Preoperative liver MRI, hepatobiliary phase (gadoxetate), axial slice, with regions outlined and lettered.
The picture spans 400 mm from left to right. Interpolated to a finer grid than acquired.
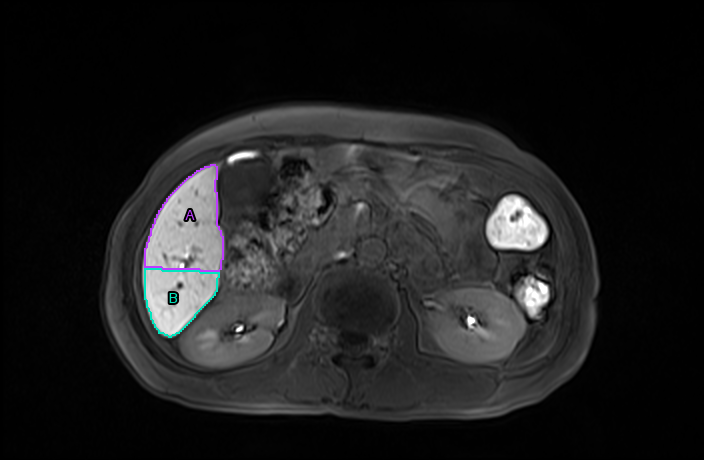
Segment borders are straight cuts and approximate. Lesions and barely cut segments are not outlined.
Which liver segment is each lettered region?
A: segment V (right anterior section, inferior)
B: segment VI (right posterior section, inferior)